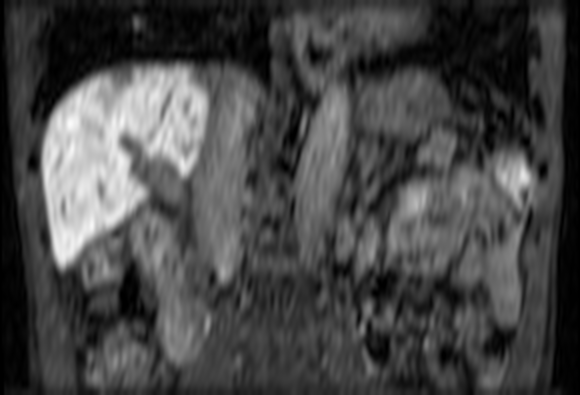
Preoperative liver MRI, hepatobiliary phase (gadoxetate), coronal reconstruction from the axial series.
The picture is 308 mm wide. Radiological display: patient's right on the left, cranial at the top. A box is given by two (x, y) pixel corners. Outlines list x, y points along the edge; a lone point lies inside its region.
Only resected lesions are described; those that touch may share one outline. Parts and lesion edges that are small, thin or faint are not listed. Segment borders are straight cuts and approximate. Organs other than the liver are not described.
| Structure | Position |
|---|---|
| Couinaud segment V | outline (42, 165) (153, 165) (153, 169) (145, 185) (145, 195) (126, 216) (121, 216) (110, 229) (99, 229) (96, 236) (89, 236) (68, 262) (59, 262) (52, 248) |
| Couinaud segment VIII | outline (107, 66) (188, 66) (198, 72) (207, 116) (203, 136) (191, 146) (188, 164) (173, 164) (170, 157) (162, 164) (42, 164) (44, 139) (56, 106) (75, 86) (82, 86) |
| lesion | outline (107, 66) (132, 66) (135, 74) (132, 85) (111, 85) (112, 74) (106, 70); lying in Couinaud segment VIII; measuring 17 mm on this slice; hypointense to the surrounding liver |